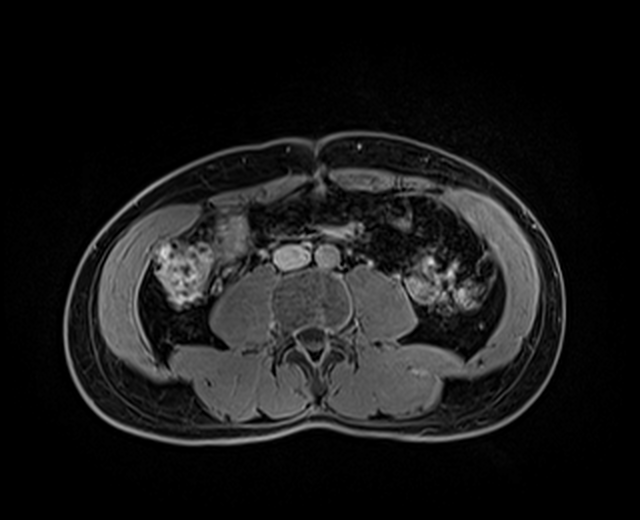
Liver MRI in the hepatobiliary phase after gadoxetic acid, axial image.
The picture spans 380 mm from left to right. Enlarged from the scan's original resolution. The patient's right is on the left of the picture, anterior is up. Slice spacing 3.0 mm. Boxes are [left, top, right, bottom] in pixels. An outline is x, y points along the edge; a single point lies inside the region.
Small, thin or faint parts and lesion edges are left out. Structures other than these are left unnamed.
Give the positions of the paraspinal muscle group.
The right paraspinal muscle group lies at [196, 354, 311, 419]. The left paraspinal muscle group occupies [330, 354, 441, 415].